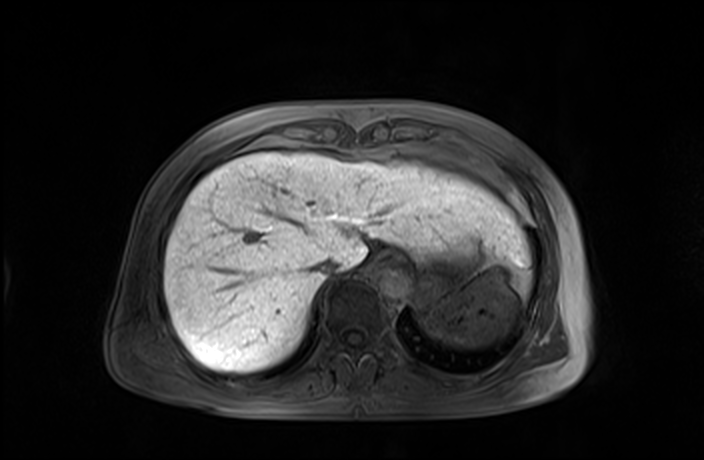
Liver MRI in the hepatobiliary phase after gadoxetic acid, transverse slice.
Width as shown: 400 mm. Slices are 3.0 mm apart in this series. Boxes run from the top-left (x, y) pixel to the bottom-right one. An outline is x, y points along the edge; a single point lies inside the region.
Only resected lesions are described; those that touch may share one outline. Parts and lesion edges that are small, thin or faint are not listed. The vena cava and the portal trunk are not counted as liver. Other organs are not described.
Located structures:
- Liver: outline 256,152 411,162 463,176 509,210 525,236 531,263 520,267 481,235 416,247 358,231 367,253 357,265 344,267 327,255 315,264 325,279 313,292 301,337 287,355 255,369 210,367 188,349 172,321 166,246 198,182 230,160
- Spleen: (422, 272) to (519, 347)
No lesion that was later resected is cut by this slice.